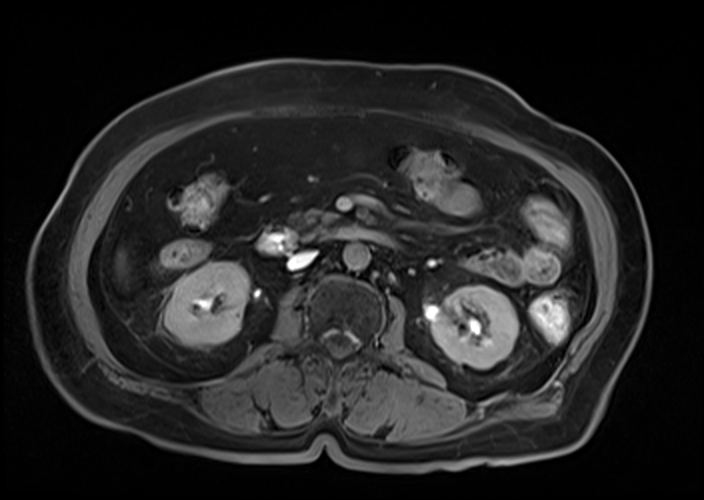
Gadoxetic acid (Gd-EOB-DTPA) enhanced liver MRI, hepatobiliary phase, axial slice.
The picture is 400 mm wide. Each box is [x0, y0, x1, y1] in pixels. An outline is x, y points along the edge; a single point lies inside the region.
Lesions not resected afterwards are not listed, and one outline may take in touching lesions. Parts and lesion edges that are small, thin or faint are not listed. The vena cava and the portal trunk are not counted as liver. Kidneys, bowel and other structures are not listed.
{"liver": "[114, 246, 127, 277]", "right paraspinal muscle group (erector spinae)": "[202, 362, 321, 429]", "left paraspinal muscle group (erector spinae)": "[340, 374, 463, 439]"}